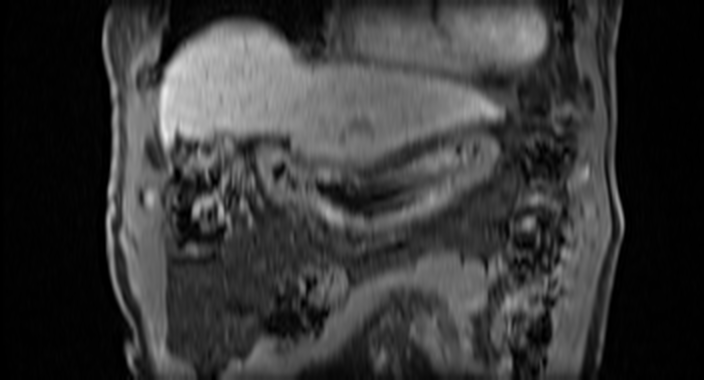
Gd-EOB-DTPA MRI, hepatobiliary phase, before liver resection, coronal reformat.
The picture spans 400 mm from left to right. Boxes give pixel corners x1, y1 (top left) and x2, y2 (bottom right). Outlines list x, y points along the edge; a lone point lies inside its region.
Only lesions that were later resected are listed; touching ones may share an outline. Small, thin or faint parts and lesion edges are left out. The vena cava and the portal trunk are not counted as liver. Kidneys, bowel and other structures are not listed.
{"liver": "x1=158 y1=16 x2=503 y2=163"}